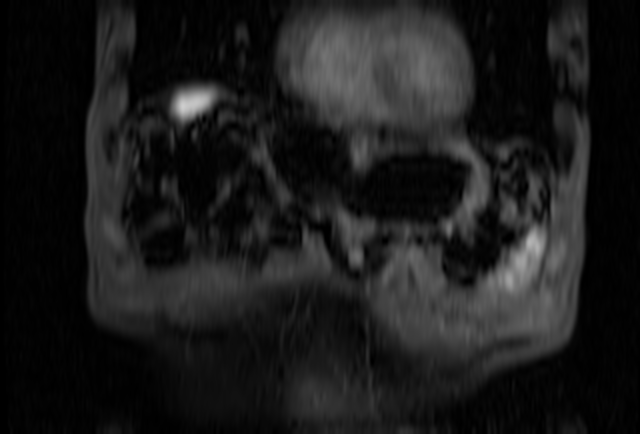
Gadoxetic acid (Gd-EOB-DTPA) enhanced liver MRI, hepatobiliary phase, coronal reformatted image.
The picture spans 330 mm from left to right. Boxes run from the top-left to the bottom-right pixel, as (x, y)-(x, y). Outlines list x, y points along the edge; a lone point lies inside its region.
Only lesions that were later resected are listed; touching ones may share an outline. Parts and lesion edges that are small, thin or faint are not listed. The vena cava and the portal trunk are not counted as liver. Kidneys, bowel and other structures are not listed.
The liver lies at (166, 81)-(221, 128).
This slice passes through no resected lesion.